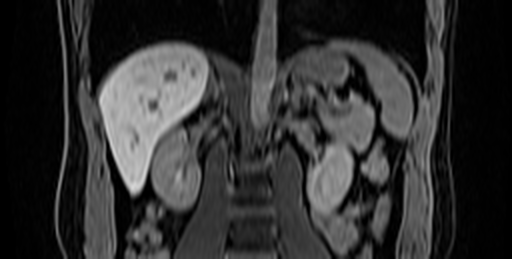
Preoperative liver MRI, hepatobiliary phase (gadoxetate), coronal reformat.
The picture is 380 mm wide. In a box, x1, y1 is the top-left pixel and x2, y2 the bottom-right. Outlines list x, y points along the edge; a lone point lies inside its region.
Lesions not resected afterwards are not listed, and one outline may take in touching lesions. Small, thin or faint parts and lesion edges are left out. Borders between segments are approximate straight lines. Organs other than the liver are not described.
Segment VI (right posterior section, inferior) lies at outline 101,93 201,93 197,104 189,112 185,112 179,120 175,120 169,128 165,128 159,134 151,150 145,180 137,193 132,193 128,189 116,164 100,108. Segment VII (right posterior section, superior) occupies outline 163,40 180,40 183,45 193,45 203,53 207,61 207,79 202,92 102,92 104,82 116,65 120,65 138,49 160,45.
No resected lesion lies on this slice.